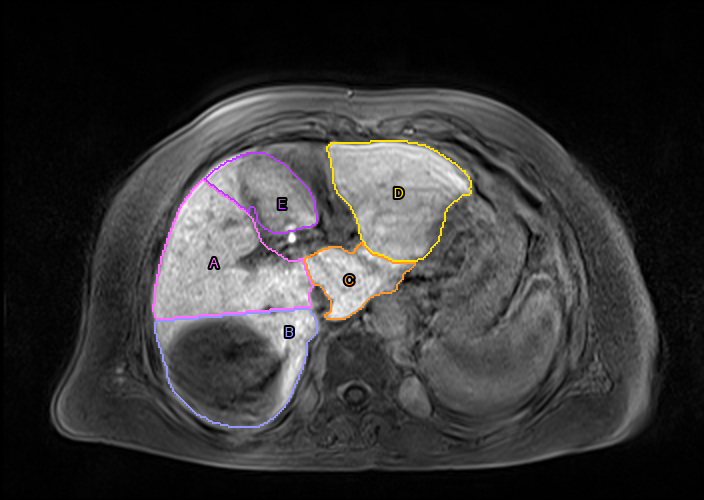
Liver MRI in the hepatobiliary phase after gadoxetic acid, axial slice, with lettered outlines.
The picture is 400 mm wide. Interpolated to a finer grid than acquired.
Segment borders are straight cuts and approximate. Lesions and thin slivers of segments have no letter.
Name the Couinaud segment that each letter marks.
A: segment V
B: segment VI
C: segment I
D: segment III
E: segment IV